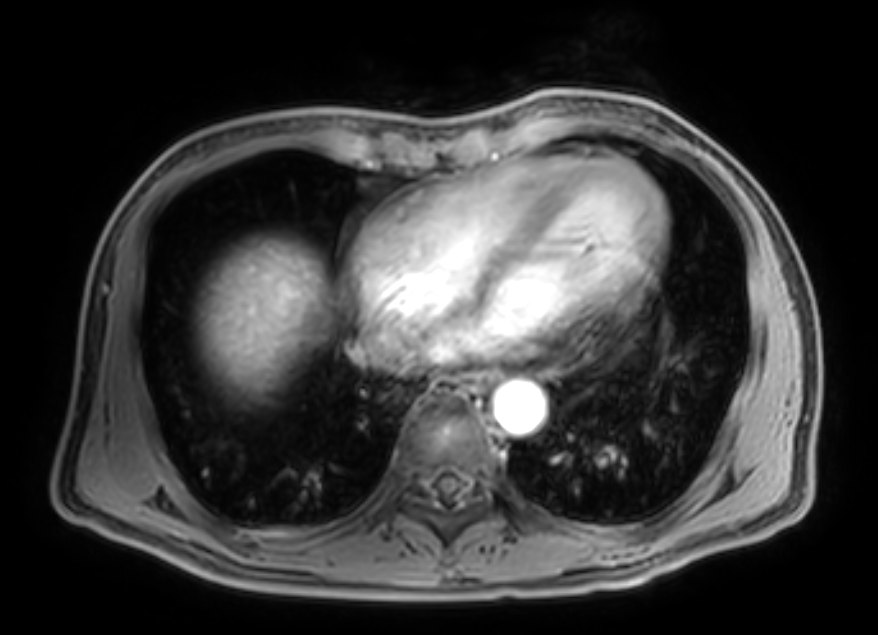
Liver MRI in the hepatobiliary phase after gadoxetic acid: 11 axial images, cranial to caudal.
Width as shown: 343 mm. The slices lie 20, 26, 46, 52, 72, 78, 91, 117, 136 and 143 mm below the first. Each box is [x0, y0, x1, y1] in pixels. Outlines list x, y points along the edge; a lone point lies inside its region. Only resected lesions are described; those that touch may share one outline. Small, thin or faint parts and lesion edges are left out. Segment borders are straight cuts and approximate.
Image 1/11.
Seen here: segments 7 and 8.
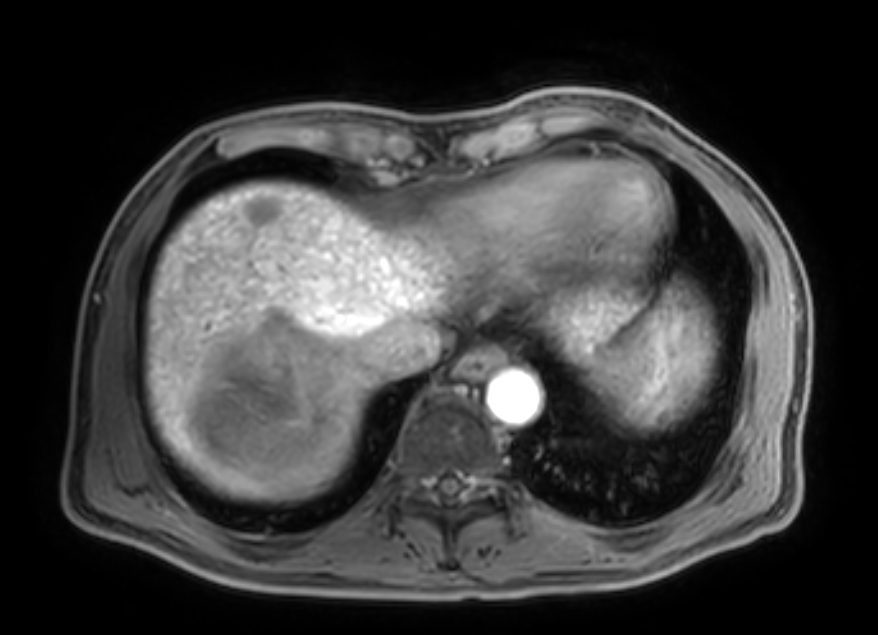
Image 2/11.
Seen here: segments 2, 4, 7 and 8. Lesion 1 at [182, 309, 378, 491], lying in segment 7, partly also segment 8, 79 mm across on this slice, hypointense to the surrounding liver. Lesion 2 at [247, 196, 285, 225], in segment 4 with extension into segment 8, longest diameter 16 mm here, darker than the surrounding parenchyma.
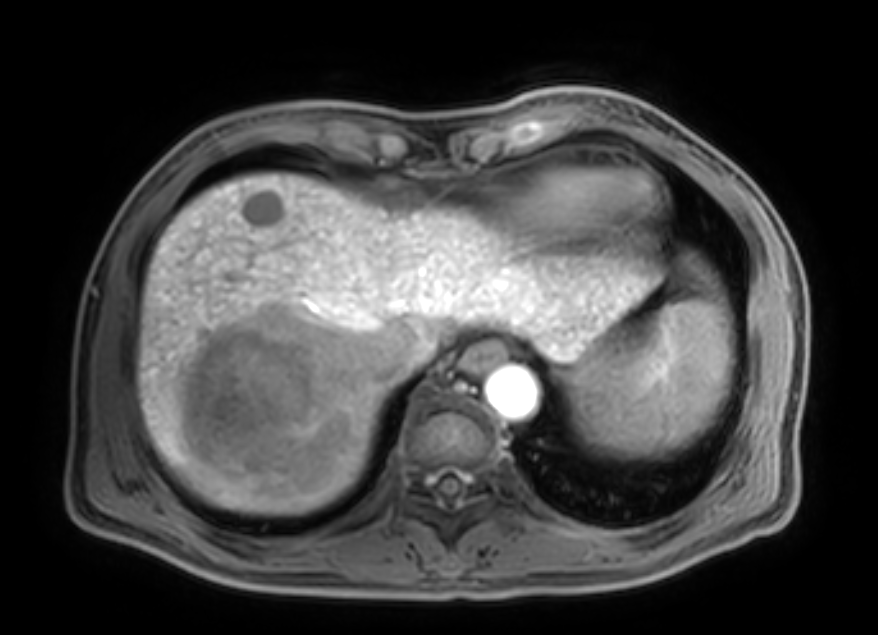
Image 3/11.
Seen here: segments 2, 4, 7 and 8. Lesion 1 at [176, 298, 412, 508], in segment 7 with extension into segment 8, 101 mm across on this slice, hypointense relative to the liver. Lesion 2 at [244, 191, 286, 225], located in segment 4, extending into segment 8, longest diameter 18 mm here, darker than the surrounding parenchyma.
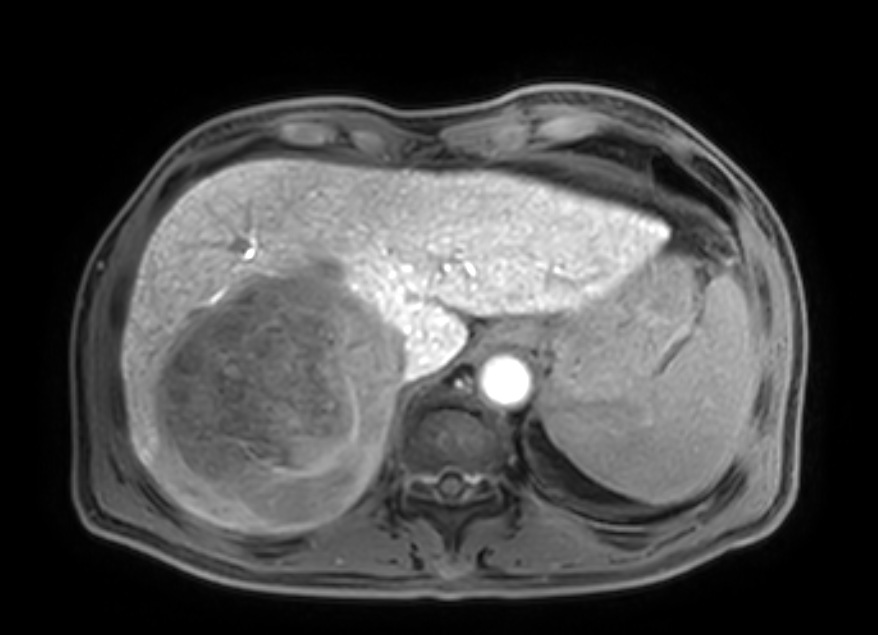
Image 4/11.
Seen here: segments 1, 2, 4, 7 and 8. Lesion 1 at [156, 261, 404, 531], lying in segment 7, partly also segment 8, 108 mm across on this slice.
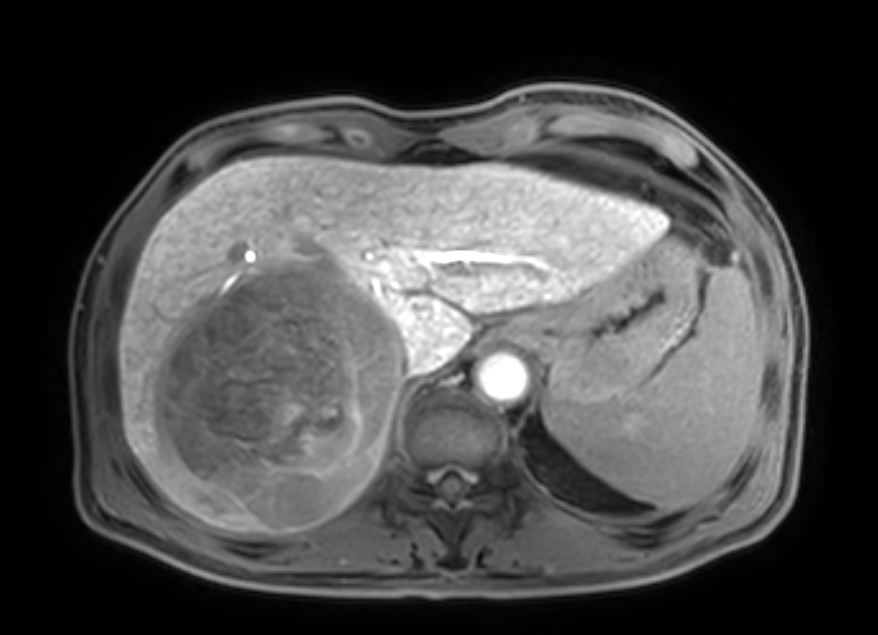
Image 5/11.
Seen here: segments 1, 2, 4, 7 and 8. Lesion 1 at [159, 256, 407, 530], lying in segment 7, extending into segment 8, 110 mm across on this slice.
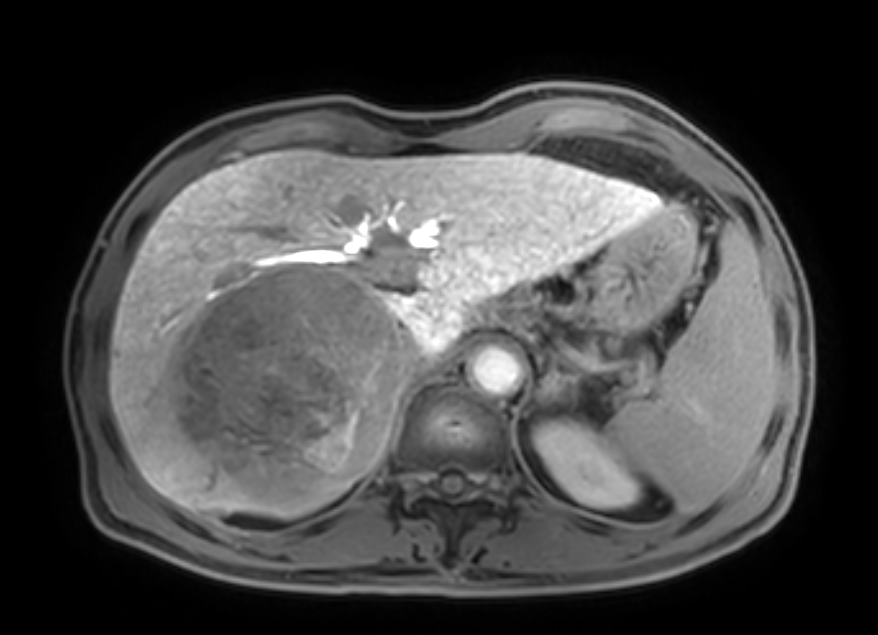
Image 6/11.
Seen here: segments 1, 3, 4, 5 and 6. Lesion 1 at [174, 266, 414, 514], in segment 6 with extension into segment 5, measuring 98 mm on this slice. Lesion 3 at [338, 197, 363, 224], located in segment 4, longest diameter 11 mm here, hypointense to the surrounding liver.
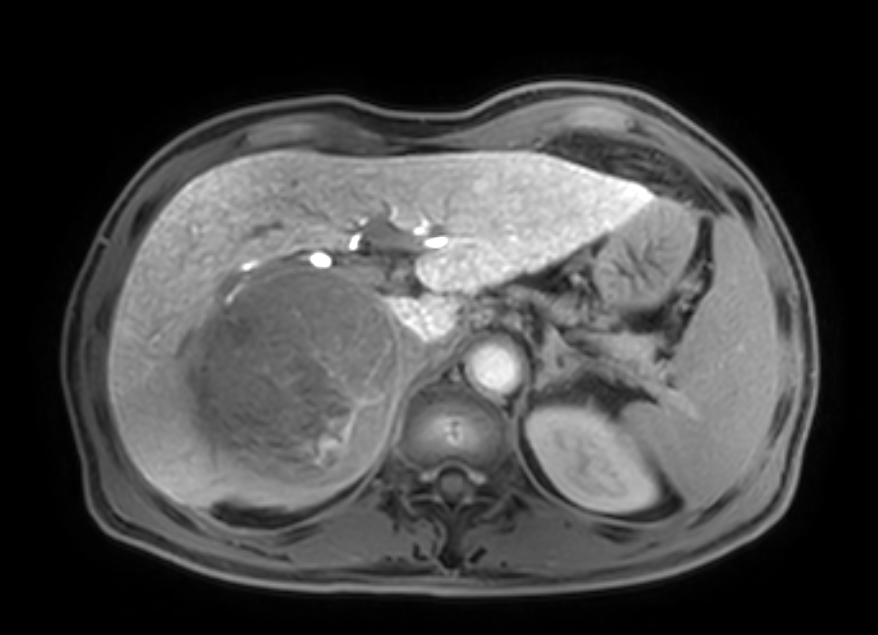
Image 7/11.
Seen here: segments 1, 3, 4, 5 and 6. Lesion 1 at [181, 269, 424, 490], lying in segment 6 with extension into segment 5, measuring 96 mm on this slice.
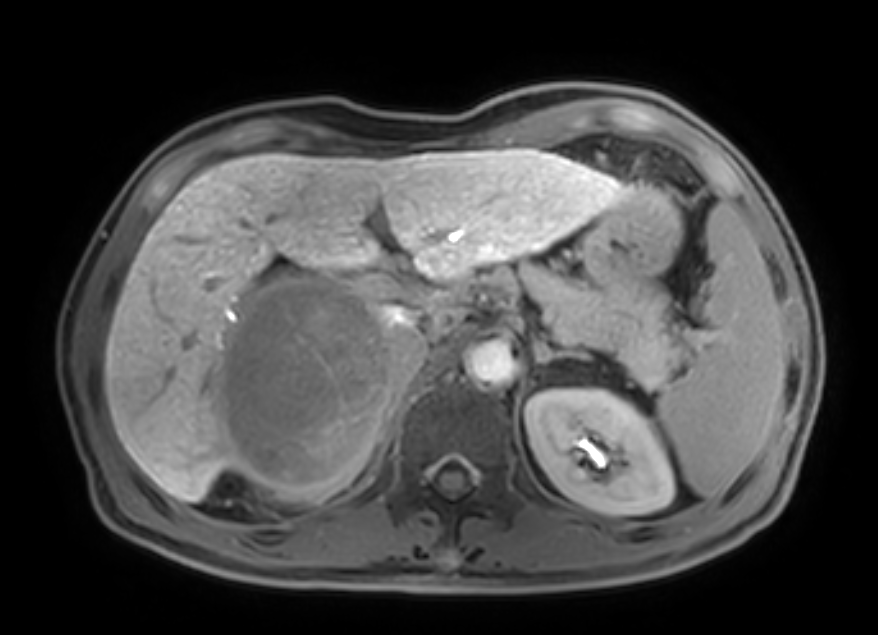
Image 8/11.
Seen here: segments 3, 4, 5 and 6. Lesion 1 at [218, 283, 394, 491], lying in segment 6, extending into segment 5, measuring 82 mm on this slice.
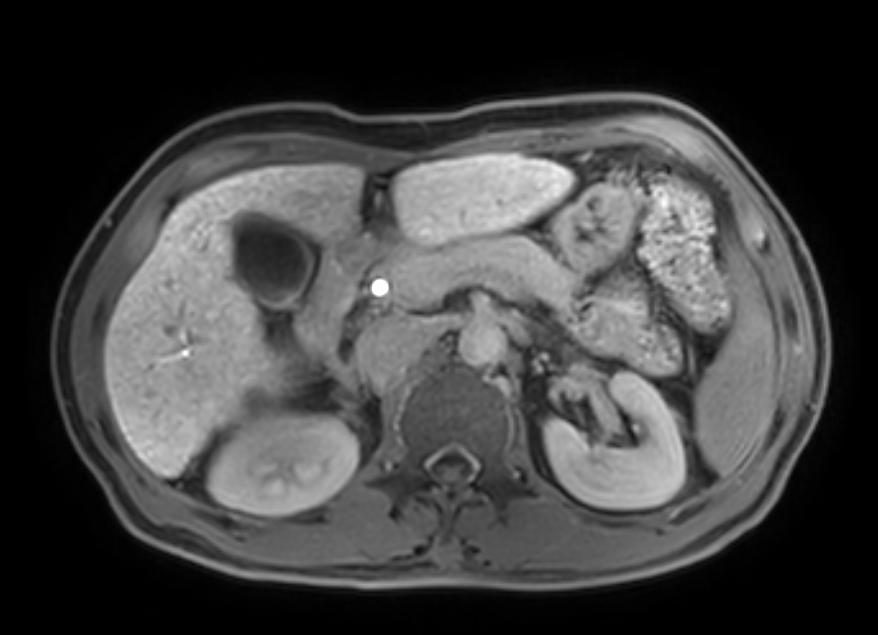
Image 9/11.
Seen here: segments 3, 4, 5 and 6.
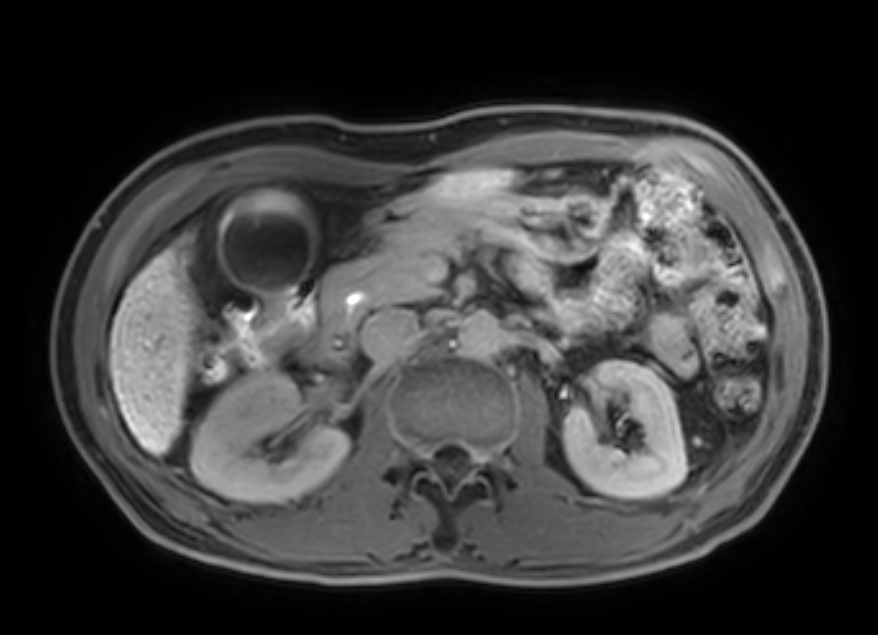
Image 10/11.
Seen here: the liver.
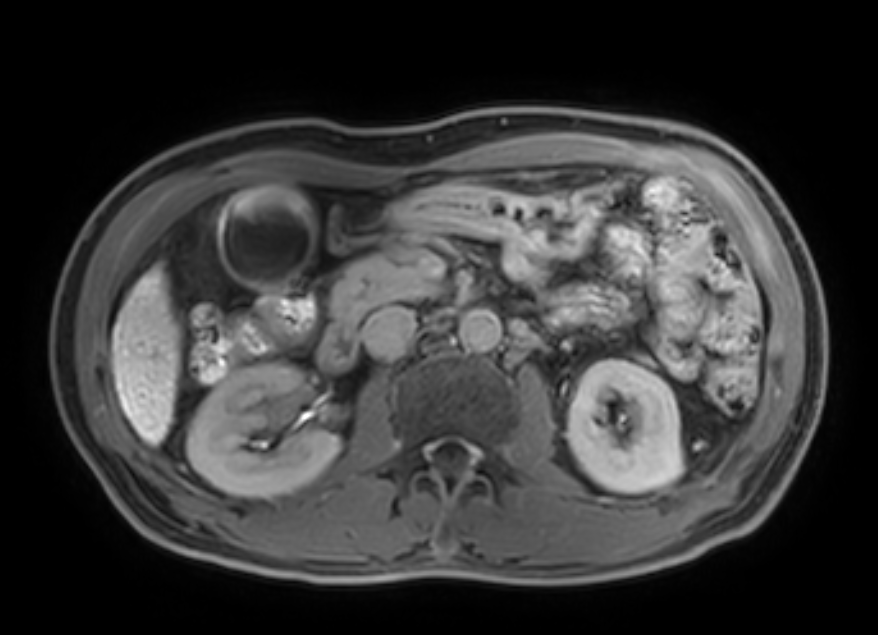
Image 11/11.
Seen here: the liver.
Summary: lesion 1 in segments 5, 6, 7 and 8, up to 110 mm across; lesion 2 in segment 4, extending into segment 8, up to 18 mm across; lesion 3 in segment 4, up to 11 mm across; later resected.